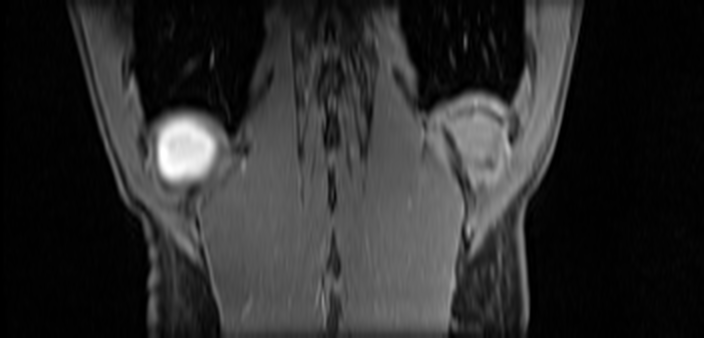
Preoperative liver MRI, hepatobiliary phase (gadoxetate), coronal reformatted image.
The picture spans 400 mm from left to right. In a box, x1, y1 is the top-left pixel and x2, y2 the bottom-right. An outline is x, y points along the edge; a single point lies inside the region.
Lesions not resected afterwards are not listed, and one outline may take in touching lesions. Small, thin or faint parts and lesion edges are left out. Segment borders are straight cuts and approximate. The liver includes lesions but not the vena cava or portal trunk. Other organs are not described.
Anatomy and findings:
- Liver: x1=158 y1=117 x2=213 y2=179
- Spleen: x1=464 y1=121 x2=487 y2=147
No lesion that was later resected is cut by this slice.